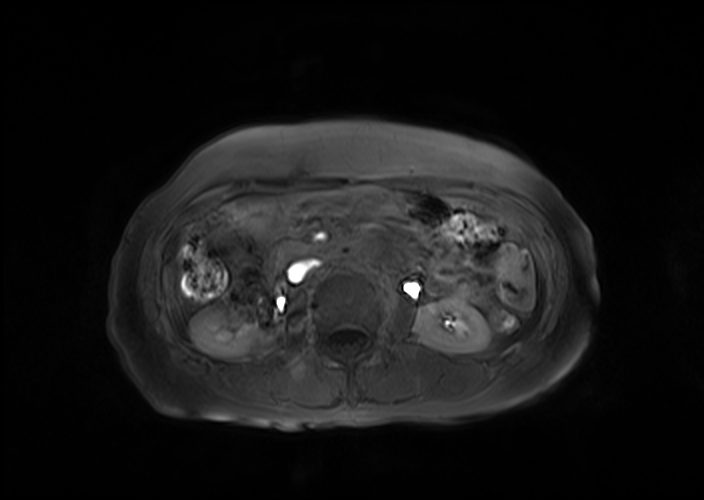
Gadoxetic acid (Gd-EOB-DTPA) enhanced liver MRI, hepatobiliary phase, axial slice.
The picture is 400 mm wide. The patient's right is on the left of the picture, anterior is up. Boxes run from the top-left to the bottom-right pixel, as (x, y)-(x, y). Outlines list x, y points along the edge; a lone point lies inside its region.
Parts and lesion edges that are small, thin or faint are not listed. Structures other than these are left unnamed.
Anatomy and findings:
- Right paraspinal muscle group (erector spinae): (305, 385)
- Left paraspinal muscle group (erector spinae): (403, 378)